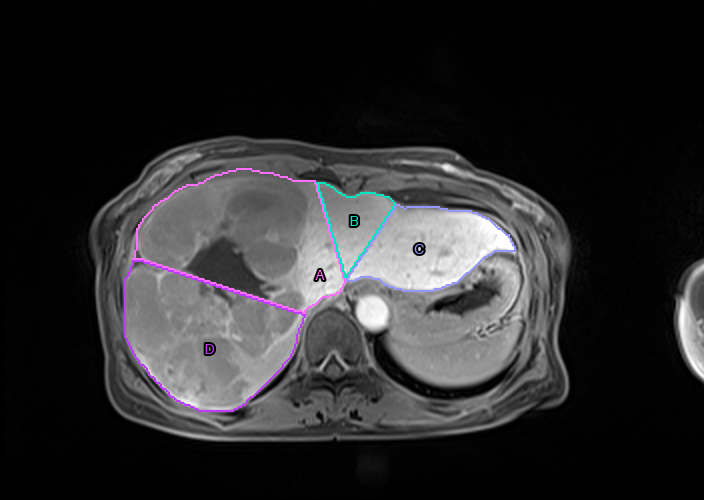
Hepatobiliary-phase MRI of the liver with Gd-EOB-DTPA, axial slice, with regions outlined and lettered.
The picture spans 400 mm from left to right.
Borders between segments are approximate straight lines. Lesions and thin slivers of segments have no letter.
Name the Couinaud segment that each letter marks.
A: segment VIII
B: segment IV
C: segment II
D: segment VII